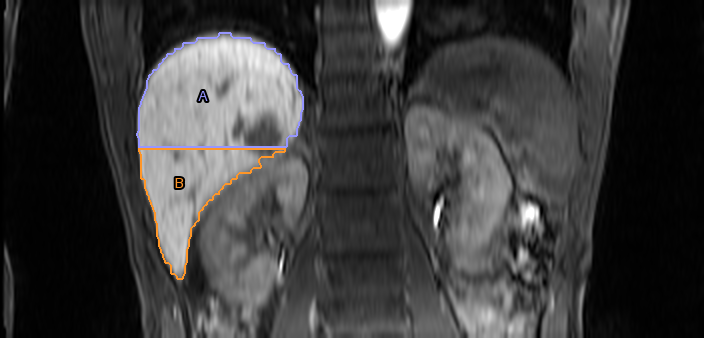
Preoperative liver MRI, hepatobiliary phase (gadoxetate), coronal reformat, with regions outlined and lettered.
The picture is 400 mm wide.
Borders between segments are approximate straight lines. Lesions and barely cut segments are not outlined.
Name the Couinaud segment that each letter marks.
A: S7
B: S6